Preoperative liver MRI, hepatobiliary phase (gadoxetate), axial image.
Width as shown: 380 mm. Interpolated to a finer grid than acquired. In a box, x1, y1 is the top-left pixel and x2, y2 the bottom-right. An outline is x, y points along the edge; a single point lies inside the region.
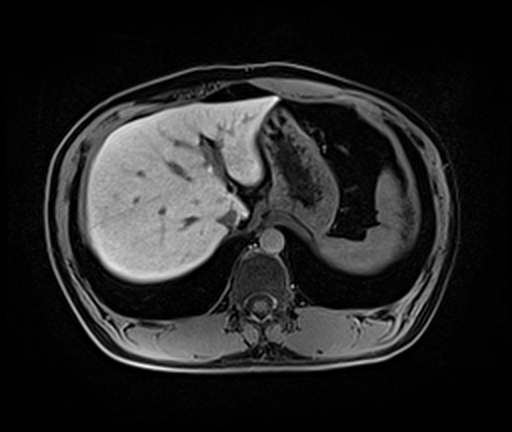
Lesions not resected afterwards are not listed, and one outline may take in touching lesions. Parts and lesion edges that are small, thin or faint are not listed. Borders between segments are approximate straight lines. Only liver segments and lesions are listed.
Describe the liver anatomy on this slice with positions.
Segment 1 lies at x1=224 y1=192 x2=247 y2=217. Segment 3 occupies x1=204 y1=96 x2=275 y2=183. Segment 4 is seen at outline 190,104 203,104 211,137 200,135 199,149 227,190 223,199 120,129 134,120 157,114 162,110. Segment 7 lies at x1=88 y1=218 x2=225 y2=281. Segment 8 lies at outline 118,128 223,200 223,207 227,211 219,219 198,217 88,223 90,170 106,138.